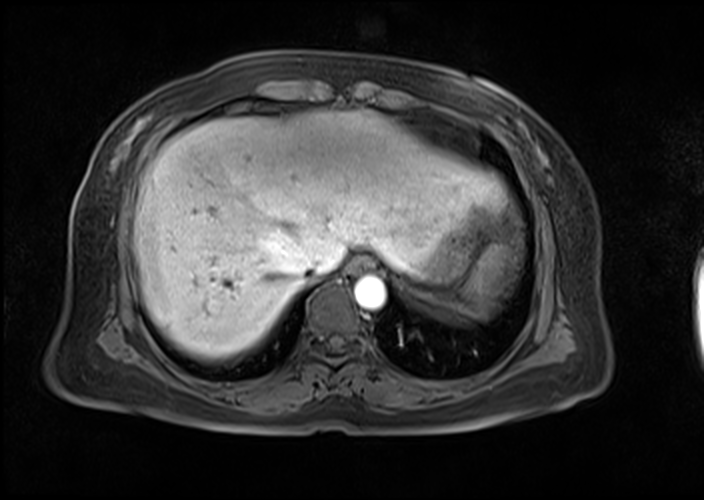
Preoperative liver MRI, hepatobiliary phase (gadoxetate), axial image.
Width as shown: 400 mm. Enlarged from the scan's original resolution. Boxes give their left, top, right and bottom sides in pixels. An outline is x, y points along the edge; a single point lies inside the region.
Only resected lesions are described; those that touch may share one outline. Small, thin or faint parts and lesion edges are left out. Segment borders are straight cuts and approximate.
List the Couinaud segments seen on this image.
Segments I, II, IV, VII and VIII.
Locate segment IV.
Outline (306, 112) (331, 112) (339, 116) (327, 241) (325, 249) (313, 257) (304, 253) (206, 125) (206, 122) (224, 118) (257, 118) (277, 128) (282, 120).
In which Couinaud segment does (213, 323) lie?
Segment VII.
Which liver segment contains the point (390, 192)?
Segment II.
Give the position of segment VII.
Outline (300, 276) (303, 276) (301, 287) (285, 300) (281, 315) (273, 325) (257, 341) (223, 357) (192, 357) (182, 351) (156, 323) (146, 303) (146, 298).